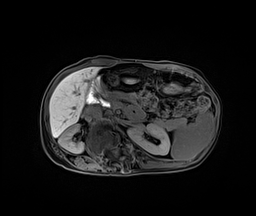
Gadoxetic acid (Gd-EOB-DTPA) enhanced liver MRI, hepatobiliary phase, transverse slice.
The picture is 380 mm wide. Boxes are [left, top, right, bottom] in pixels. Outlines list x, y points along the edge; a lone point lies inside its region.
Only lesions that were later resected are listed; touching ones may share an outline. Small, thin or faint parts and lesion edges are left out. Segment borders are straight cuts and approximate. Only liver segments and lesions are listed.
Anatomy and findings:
- Couinaud segment IV: outline 90,67 98,67 99,68 98,69 98,70 96,72 96,73 94,75 93,75 92,76 90,74 89,71 86,68 89,68
- Couinaud segment V: outline 82,69 86,69 91,76 86,82 87,86 84,93 84,101 80,110 54,91 60,82 67,76
- Couinaud segment VI: outline 54,92 80,111 77,120 67,126 57,136 53,135 50,124 50,100
No resected lesion lies on this slice.